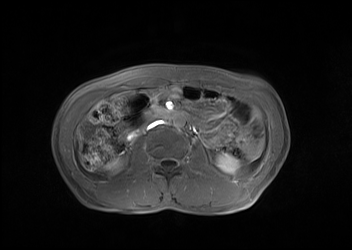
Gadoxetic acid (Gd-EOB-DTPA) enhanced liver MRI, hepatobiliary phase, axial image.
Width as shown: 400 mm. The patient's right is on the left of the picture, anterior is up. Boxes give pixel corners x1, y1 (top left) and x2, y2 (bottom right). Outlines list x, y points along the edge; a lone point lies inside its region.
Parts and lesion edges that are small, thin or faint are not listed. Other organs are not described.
The right back muscle group (paraspinal) is seen at x1=97 y1=174 x2=165 y2=207. Left back muscle group (paraspinal): (213, 189).